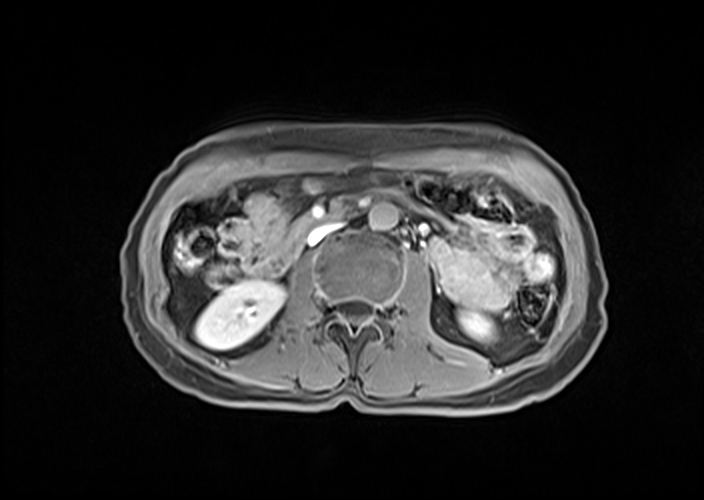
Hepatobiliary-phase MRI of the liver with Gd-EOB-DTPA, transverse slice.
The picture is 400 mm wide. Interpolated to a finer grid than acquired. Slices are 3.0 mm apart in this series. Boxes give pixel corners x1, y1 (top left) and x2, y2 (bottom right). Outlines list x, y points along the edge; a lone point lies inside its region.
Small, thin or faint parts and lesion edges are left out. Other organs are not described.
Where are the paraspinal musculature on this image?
Right paraspinal musculature: x1=232 y1=338 x2=345 y2=389. Left paraspinal musculature: x1=358 y1=346 x2=489 y2=397.